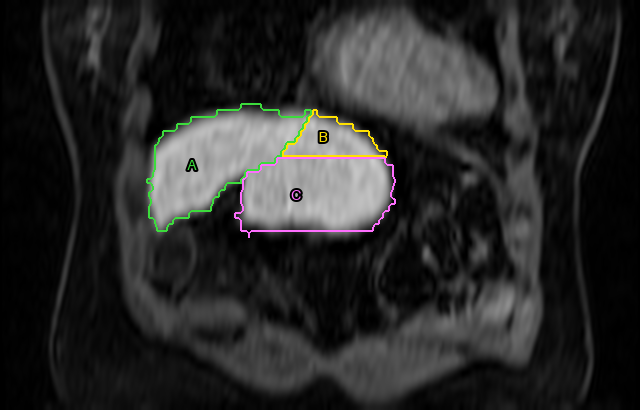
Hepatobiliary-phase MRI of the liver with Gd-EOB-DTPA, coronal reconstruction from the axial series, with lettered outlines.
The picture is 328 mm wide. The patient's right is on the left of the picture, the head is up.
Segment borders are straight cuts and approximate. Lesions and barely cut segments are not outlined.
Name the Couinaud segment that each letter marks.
A: S4
B: S2
C: S3